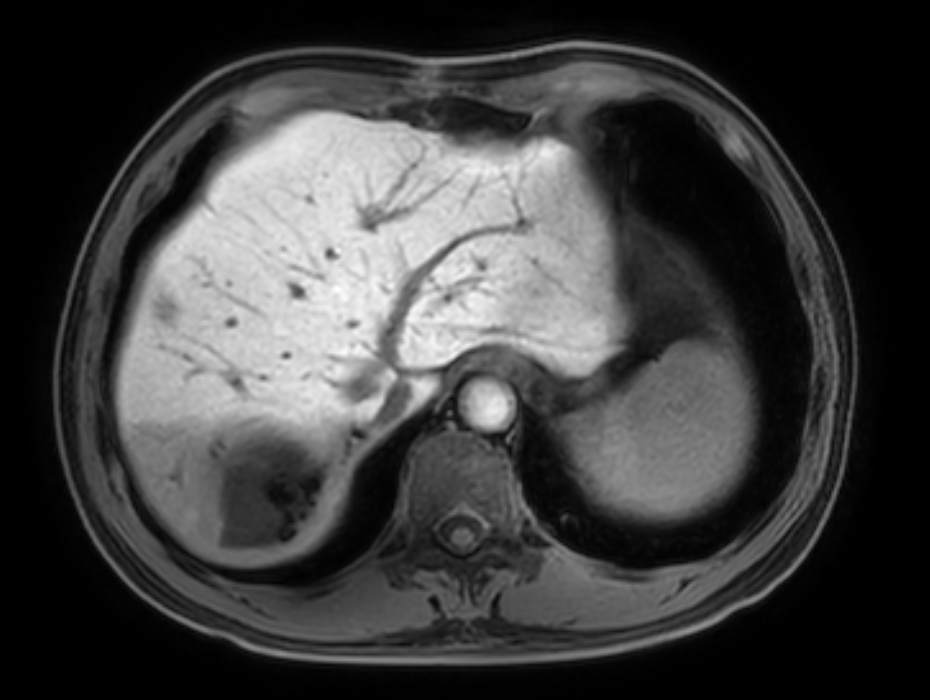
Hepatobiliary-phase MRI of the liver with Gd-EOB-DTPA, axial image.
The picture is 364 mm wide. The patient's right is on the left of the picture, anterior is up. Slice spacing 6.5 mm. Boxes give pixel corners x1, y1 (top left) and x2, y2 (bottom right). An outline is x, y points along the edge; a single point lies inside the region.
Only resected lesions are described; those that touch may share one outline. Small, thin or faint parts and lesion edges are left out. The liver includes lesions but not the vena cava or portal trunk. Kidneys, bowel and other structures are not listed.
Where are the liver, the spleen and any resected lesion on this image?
The liver is seen at outline 317,112 373,112 462,151 530,141 569,146 607,205 621,334 586,378 512,345 466,346 442,366 431,399 411,411 413,378 394,375 379,413 348,432 338,505 314,542 287,563 209,566 155,519 131,467 118,432 119,354 156,248 168,243 214,170 282,122. The spleen occupies outline 689,339 705,343 731,362 747,396 748,431 731,477 716,493 688,508 643,508 600,493 573,458 574,428 580,420 607,412 642,372. Focal liver lesion 1 lies at outline 160,294 170,296 180,304 179,317 175,323 163,323 157,316 154,300, measuring 13 mm on this slice, hypointense relative to the liver. Focal liver lesion 2 is seen at outline 267,439 301,443 326,468 327,483 317,494 311,521 283,547 221,547 219,477 237,450, longest diameter 52 mm here, darker than the surrounding parenchyma.